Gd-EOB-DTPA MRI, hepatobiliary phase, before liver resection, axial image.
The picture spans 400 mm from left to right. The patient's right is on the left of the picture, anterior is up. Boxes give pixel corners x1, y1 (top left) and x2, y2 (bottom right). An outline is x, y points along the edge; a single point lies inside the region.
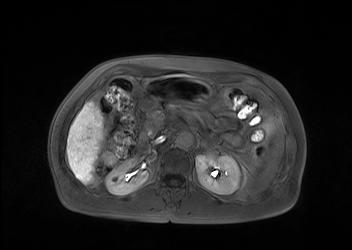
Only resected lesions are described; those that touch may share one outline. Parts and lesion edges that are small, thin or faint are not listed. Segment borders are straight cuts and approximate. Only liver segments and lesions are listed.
Segment V lies at (86, 132). Segment VI is seen at (82, 162).